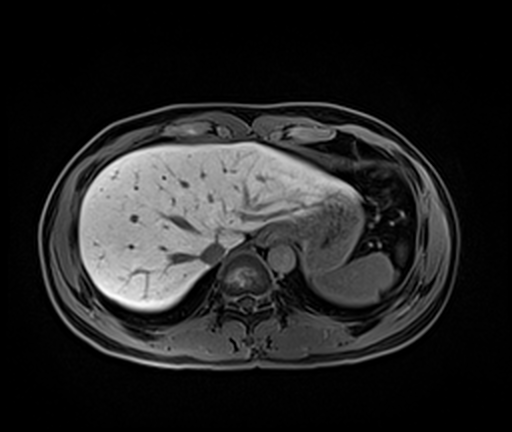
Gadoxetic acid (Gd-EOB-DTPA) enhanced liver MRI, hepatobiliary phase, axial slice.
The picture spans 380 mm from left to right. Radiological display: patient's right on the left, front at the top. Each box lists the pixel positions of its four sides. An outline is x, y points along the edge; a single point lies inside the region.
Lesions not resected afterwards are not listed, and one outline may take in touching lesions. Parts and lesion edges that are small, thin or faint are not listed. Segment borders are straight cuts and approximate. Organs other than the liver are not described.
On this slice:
- Segment 1: (228, 239)
- Segment 2: (259, 185)
- Segment 4: (186, 178)
- Segment 7: (143, 280)
- Segment 8: (119, 214)
No lesion that was later resected is cut by this slice.